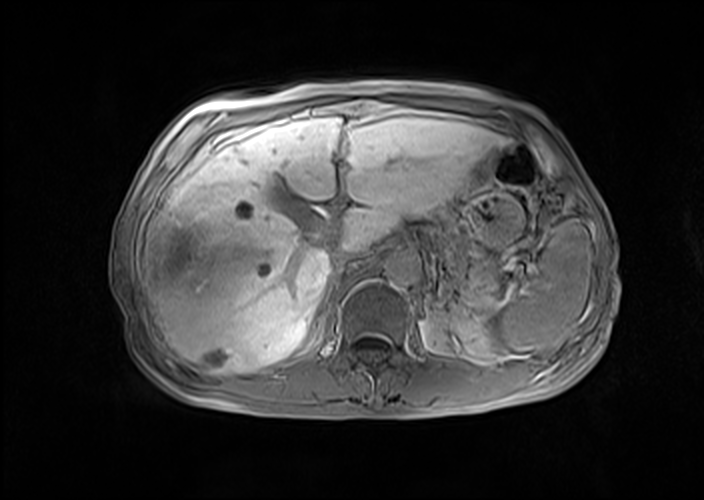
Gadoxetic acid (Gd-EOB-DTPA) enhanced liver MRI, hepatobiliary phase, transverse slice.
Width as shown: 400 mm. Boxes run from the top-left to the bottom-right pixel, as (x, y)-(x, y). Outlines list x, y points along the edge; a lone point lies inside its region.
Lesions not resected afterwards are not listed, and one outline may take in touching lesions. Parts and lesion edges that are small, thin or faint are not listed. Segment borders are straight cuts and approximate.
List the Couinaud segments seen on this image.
Segments 1, 3, 4, 5 and 6.
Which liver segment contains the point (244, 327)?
Segment 6.
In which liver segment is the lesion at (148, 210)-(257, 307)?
Segment 5 with extension into segment 6.
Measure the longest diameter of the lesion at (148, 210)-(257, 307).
About 64 mm.